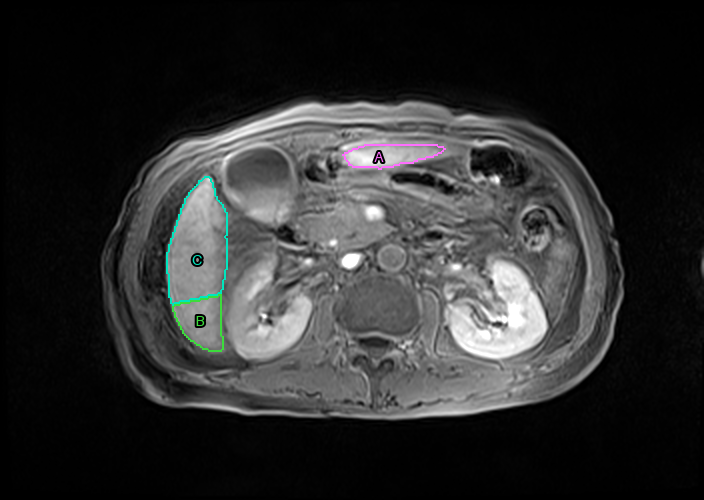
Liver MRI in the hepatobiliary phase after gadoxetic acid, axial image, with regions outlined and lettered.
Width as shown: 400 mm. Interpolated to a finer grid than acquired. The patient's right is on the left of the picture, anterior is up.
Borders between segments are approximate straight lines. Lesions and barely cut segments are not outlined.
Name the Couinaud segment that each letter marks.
A: segment III
B: segment VI
C: segment V